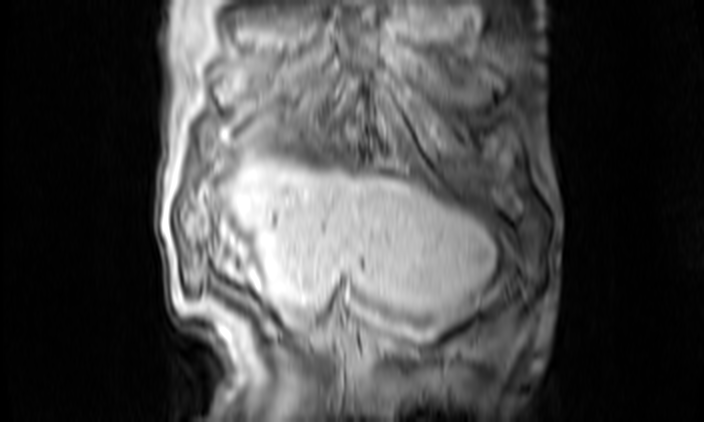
Preoperative liver MRI, hepatobiliary phase (gadoxetate), coronal reformat.
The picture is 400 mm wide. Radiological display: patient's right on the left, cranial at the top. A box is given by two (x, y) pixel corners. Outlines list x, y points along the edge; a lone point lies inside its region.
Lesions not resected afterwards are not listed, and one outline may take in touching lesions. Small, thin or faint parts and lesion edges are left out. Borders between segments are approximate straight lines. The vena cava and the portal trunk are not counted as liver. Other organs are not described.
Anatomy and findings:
- Liver: (216, 111)-(497, 326)